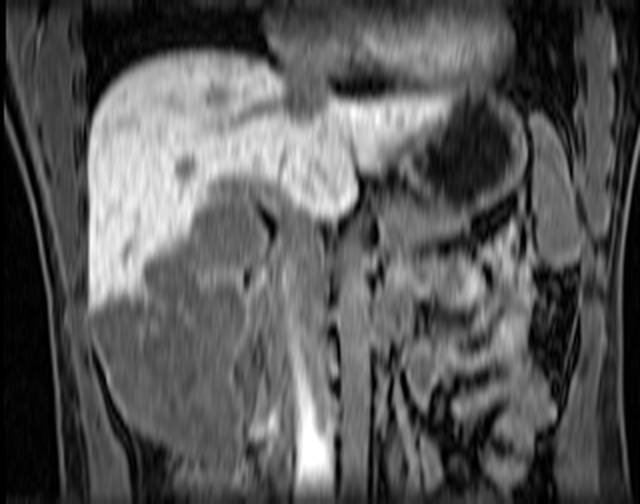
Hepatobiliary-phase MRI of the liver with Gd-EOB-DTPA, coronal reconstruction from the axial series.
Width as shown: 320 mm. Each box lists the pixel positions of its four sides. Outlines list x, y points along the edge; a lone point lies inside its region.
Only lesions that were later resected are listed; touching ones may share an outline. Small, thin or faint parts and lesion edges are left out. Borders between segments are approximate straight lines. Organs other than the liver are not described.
On this slice:
- Segment I: (321, 175)
- Segment II: (366, 128)
- Segment V: (169, 309)
- Segment VIII: (198, 119)
- Lesion 1: left=84, top=189, right=269, bottom=461; in segment V; longest diameter 141 mm here; hypointense relative to the liver
- Lesion 2: left=208, top=84, right=229, bottom=104; in segment VIII; measuring 12 mm on this slice; hypointense relative to the liver